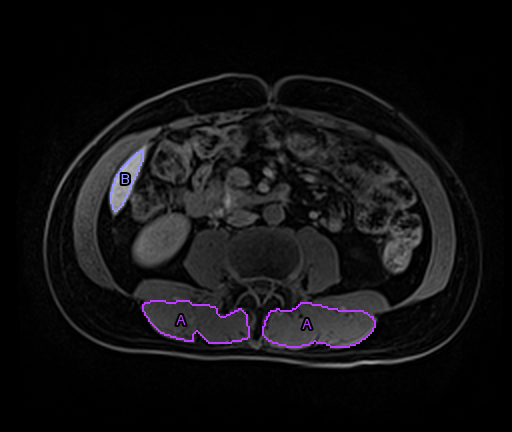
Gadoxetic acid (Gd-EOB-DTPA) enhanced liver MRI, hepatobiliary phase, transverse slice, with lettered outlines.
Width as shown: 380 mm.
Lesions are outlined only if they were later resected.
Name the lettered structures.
A: back muscle group (paraspinal)
B: liver